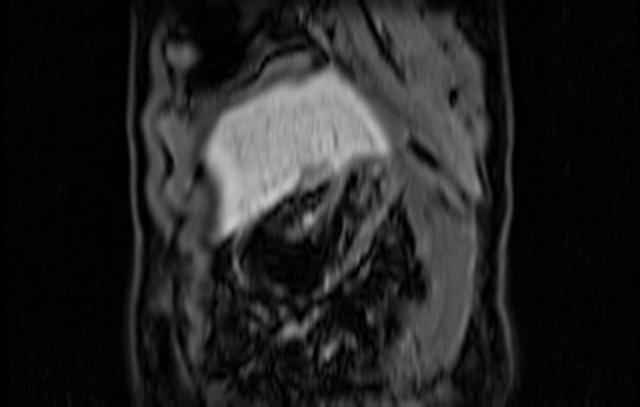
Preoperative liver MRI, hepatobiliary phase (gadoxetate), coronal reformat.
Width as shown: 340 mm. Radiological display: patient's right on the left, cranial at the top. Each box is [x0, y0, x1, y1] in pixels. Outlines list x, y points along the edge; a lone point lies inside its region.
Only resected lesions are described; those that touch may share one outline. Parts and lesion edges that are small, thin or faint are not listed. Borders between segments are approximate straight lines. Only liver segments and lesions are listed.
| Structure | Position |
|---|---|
| S2 | outline 327,68 332,68 341,79 346,79 357,94 369,103 373,108 372,118 300,117 300,103 304,100 304,91 308,89 308,80 315,73 325,73 |
| S3 | outline 299,118 378,119 383,145 378,152 353,157 350,163 335,171 334,180 321,180 314,191 306,191 296,179 294,162 |
| S4 | outline 287,79 307,80 295,120 291,190 283,191 253,219 227,225 222,219 222,187 206,156 212,131 231,107 284,85 |
| liver lesion | outline 313,153 329,154 331,162 335,165 335,179 321,180 314,191 301,191 298,185 298,165 302,164 305,158 310,158; 25 mm across on this slice; darker than the surrounding parenchyma |